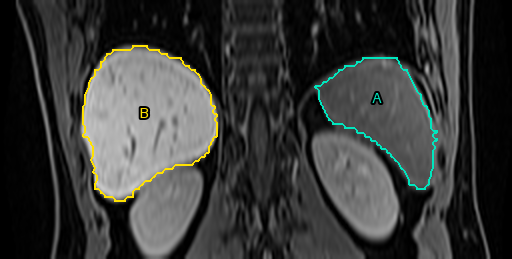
Hepatobiliary-phase MRI of the liver with Gd-EOB-DTPA, coronal reformat, with regions outlined and lettered.
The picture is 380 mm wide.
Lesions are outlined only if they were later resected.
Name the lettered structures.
A: spleen
B: liver